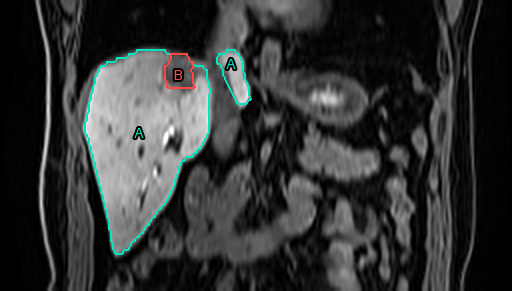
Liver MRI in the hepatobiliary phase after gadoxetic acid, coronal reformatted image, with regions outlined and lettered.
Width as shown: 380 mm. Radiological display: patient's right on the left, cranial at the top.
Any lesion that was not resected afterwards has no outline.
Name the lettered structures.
A: liver
B: focal liver lesion (later resected)